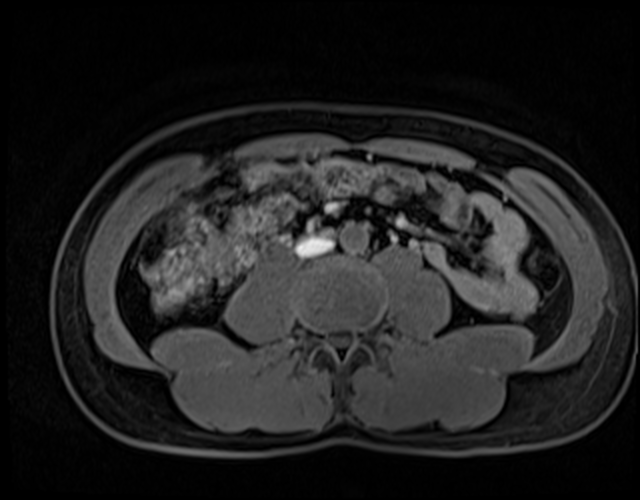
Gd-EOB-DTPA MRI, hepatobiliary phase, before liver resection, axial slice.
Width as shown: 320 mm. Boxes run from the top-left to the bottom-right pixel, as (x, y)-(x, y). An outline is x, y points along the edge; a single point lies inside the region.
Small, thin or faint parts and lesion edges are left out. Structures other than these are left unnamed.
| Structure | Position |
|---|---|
| right paraspinal muscle group (erector spinae) | outline (280, 356) (299, 356) (308, 372) (325, 380) (329, 411) (319, 425) (295, 431) (268, 431) (251, 425) (233, 431) (214, 429) (196, 421) (172, 393) (172, 384) (186, 370) (223, 368) (242, 360) (271, 360) |
| left paraspinal muscle group (erector spinae) | outline (408, 354) (435, 356) (495, 376) (503, 388) (499, 409) (479, 423) (453, 429) (446, 427) (439, 417) (399, 427) (362, 421) (354, 411) (354, 376) (362, 368) (375, 368) (391, 378) (394, 372) (388, 367) (388, 358) |